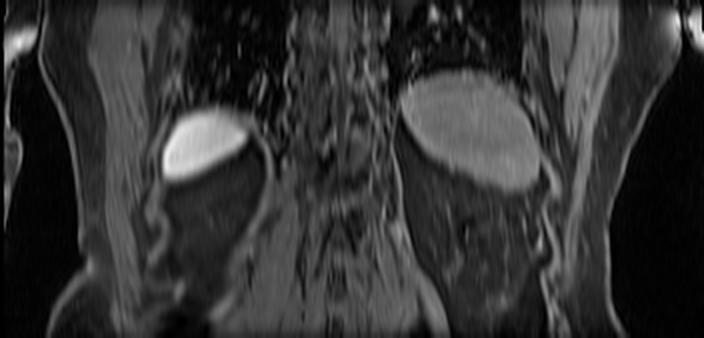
Hepatobiliary-phase MRI of the liver with Gd-EOB-DTPA, coronal reformatted image.
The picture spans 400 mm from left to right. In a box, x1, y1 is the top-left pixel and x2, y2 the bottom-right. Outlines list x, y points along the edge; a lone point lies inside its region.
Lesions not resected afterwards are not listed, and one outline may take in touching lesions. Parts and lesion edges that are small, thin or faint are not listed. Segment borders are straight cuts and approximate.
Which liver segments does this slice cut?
S6 and S7.
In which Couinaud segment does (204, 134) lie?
S7.